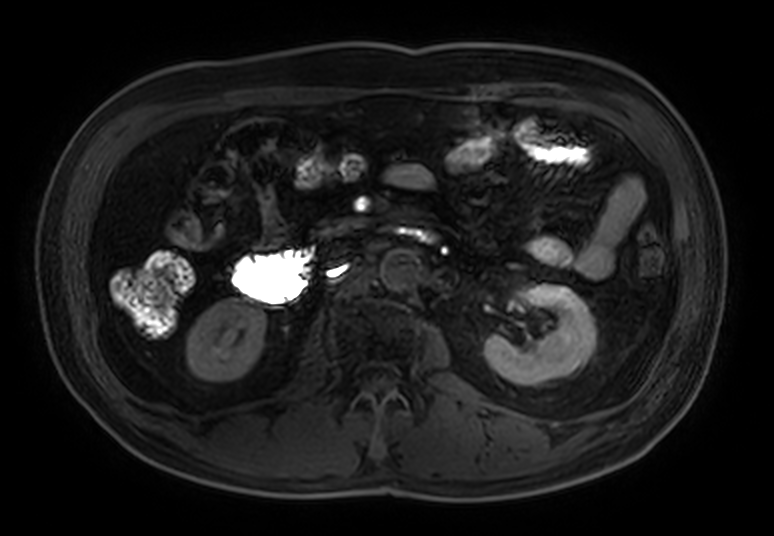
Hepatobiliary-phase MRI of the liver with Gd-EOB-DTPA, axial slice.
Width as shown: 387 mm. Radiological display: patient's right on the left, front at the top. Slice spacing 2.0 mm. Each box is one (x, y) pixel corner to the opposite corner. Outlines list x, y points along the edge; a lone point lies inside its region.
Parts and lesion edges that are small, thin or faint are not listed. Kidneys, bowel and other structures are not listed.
The right paraspinal muscle group (erector spinae) lies at (208, 394) to (369, 475). The left paraspinal muscle group (erector spinae) lies at (388, 396) to (549, 475).